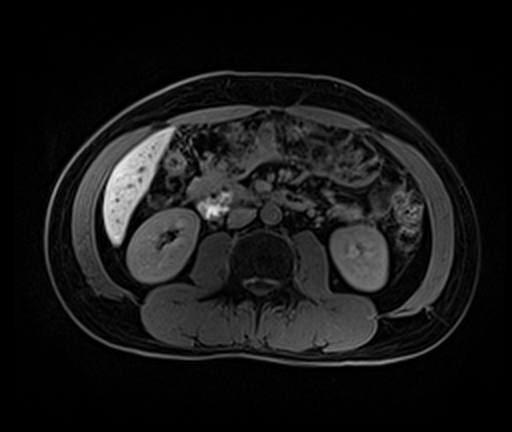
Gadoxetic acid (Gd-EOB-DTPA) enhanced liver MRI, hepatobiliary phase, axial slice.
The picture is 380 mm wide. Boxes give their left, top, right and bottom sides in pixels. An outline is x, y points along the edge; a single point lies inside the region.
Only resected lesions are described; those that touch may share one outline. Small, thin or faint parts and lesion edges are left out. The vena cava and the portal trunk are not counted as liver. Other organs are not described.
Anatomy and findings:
- Liver: outline (162, 130) (171, 130) (169, 141) (155, 164) (155, 171) (145, 191) (137, 198) (127, 218) (121, 241) (114, 243) (106, 231) (104, 221) (104, 198) (108, 180) (114, 168) (136, 146)
- Right back muscle group (paraspinal): left=140, top=302, right=249, bottom=345
- Left back muscle group (paraspinal): left=262, top=302, right=375, bottom=349